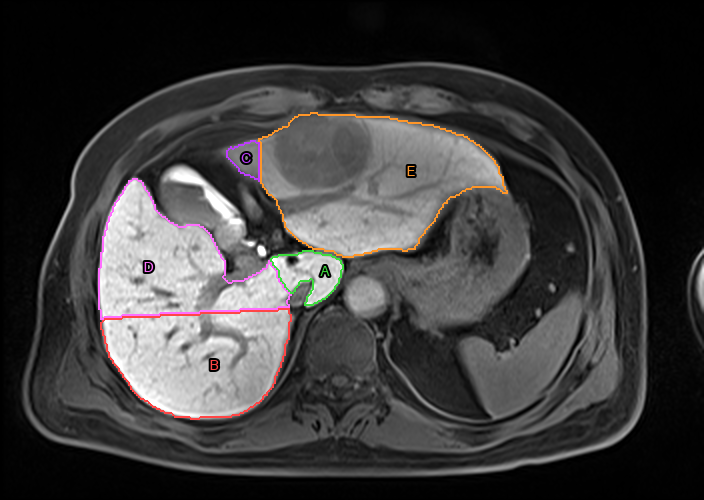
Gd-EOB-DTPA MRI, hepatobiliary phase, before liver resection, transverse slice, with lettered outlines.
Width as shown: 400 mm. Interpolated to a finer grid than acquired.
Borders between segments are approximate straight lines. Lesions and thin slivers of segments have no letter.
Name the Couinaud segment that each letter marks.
A: S1
B: S6
C: S4
D: S5
E: S3